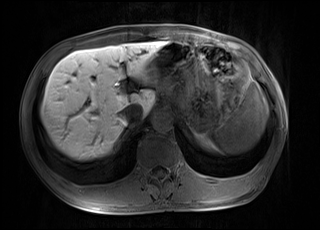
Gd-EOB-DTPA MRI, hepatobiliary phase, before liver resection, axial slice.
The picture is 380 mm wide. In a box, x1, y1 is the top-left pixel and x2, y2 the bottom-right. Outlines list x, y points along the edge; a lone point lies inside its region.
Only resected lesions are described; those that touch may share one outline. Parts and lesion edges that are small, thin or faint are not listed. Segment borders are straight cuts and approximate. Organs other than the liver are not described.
{"Couinaud segment I": "(146, 98)", "Couinaud segment III": "(136, 55)", "Couinaud segment IV": "(103, 63)", "Couinaud segment VII": "(84, 136)", "Couinaud segment VIII": "(71, 89)"}